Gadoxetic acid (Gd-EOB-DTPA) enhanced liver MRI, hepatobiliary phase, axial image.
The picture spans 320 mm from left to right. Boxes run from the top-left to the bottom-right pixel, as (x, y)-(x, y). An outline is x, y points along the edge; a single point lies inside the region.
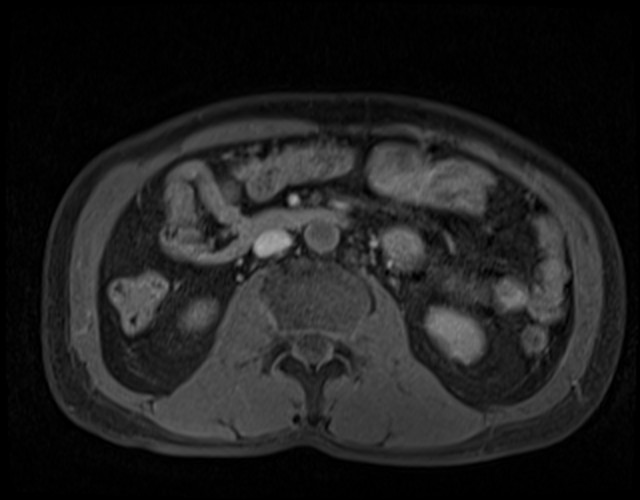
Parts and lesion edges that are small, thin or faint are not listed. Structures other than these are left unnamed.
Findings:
- Right paraspinal muscle group: (158, 374)-(303, 433)
- Left paraspinal muscle group: (324, 378)-(477, 443)